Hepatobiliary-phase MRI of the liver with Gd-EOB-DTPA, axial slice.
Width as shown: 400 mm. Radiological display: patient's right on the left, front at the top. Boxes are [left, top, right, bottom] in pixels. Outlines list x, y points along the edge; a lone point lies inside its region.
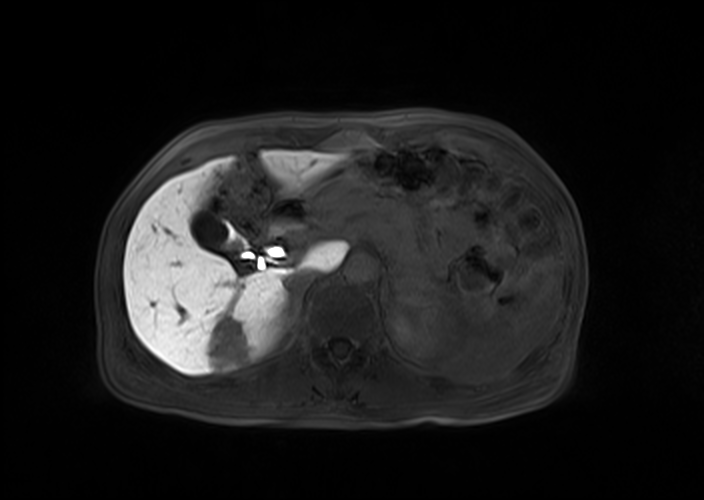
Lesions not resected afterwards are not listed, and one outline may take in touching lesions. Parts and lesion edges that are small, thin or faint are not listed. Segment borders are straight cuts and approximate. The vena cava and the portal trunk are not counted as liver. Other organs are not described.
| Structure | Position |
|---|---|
| liver | [124, 158, 285, 373] and [260, 150, 347, 187] and [302, 240, 347, 271] |
| spleen | outline 544,266 559,284 559,305 551,323 539,332 537,343 499,375 473,381 448,377 440,367 446,348 458,340 481,336 490,324 521,312 530,297 532,276 |
| liver lesion | [208, 316, 249, 373]; measuring 34 mm on this slice; hypointense relative to the liver |